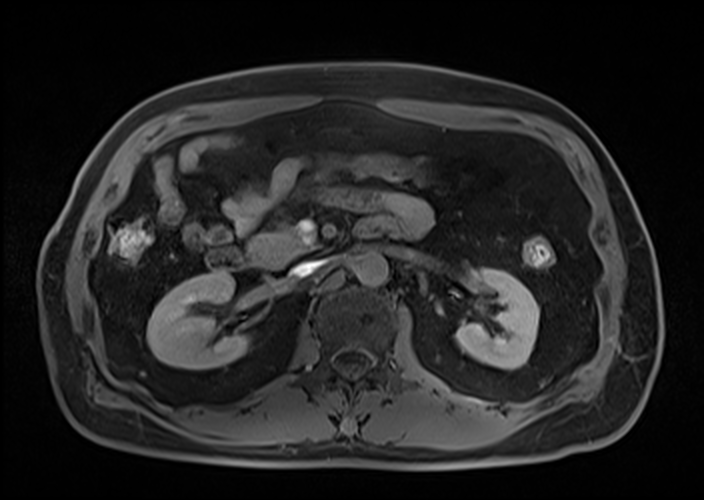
Hepatobiliary-phase MRI of the liver with Gd-EOB-DTPA, transverse slice.
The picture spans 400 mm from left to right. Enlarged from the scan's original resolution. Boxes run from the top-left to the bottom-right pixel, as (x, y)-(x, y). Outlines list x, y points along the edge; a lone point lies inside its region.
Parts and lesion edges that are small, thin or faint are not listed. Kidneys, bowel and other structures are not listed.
Right back muscle group (paraspinal): (190, 388)-(343, 441). The left back muscle group (paraspinal) lies at (356, 390)-(507, 445).